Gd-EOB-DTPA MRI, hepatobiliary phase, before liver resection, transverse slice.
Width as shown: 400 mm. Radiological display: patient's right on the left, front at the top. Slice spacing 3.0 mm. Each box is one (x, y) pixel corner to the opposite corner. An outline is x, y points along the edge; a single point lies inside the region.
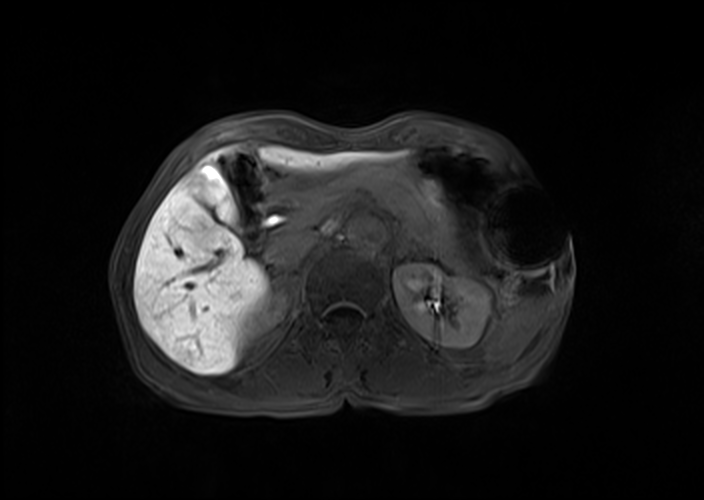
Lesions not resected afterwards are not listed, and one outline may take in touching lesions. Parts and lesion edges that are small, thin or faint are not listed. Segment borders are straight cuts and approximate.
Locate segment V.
(134, 182) to (257, 289).
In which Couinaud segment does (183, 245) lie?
Segment V.
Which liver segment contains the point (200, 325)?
Segment VI.
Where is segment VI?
(134, 272) to (267, 373).
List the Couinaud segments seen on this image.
Segments III, V and VI.